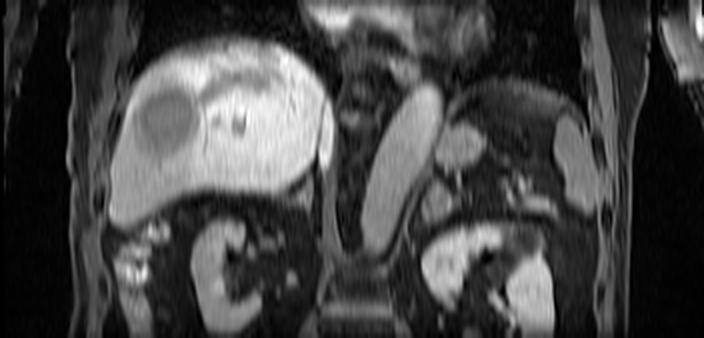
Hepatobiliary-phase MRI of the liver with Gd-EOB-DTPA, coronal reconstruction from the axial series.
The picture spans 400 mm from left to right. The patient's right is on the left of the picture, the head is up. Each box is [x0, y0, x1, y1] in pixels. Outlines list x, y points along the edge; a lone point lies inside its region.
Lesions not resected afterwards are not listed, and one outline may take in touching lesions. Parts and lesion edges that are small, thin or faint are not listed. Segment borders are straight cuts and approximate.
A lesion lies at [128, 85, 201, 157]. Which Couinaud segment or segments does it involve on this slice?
S8 with extension into S5.
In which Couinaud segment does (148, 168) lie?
S5.
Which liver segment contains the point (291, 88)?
S7.
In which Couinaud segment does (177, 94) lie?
S8.
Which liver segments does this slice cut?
S1, S5, S6, S7 and S8.